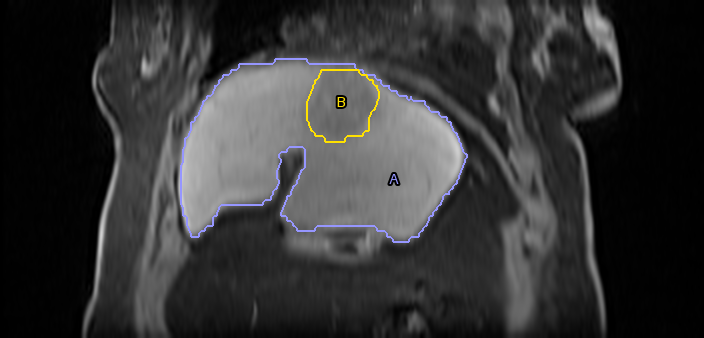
Preoperative liver MRI, hepatobiliary phase (gadoxetate), coronal reformatted image, with regions outlined and lettered.
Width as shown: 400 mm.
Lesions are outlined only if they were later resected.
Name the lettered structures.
A: liver
B: lesion (later resected)